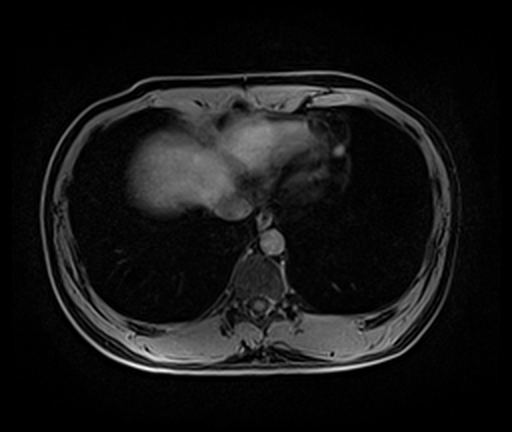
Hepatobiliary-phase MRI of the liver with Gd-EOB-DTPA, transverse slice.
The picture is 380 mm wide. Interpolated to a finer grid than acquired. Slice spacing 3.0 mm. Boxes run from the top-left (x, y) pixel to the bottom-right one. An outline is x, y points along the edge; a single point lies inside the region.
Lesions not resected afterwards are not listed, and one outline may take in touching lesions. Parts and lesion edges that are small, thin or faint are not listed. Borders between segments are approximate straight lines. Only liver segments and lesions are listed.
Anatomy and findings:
- Segment 2: (251, 143)
- Segment 4: outline 154,140 193,144 223,152 229,174 227,191 221,195 212,193 183,169 152,153 148,149 148,144
- Segment 8: outline 144,148 189,174 215,194 217,199 211,203 186,201 165,209 144,203 134,187 134,164